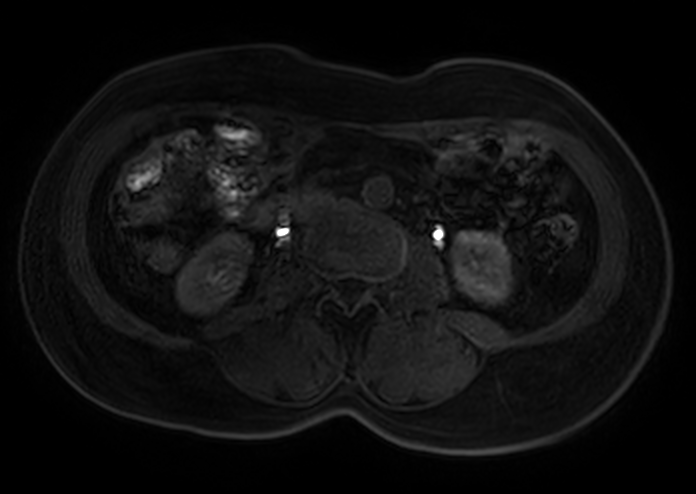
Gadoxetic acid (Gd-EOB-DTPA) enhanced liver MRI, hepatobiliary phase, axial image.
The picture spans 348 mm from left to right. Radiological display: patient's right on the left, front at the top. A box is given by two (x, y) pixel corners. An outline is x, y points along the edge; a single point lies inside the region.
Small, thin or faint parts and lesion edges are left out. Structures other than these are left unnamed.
Right back muscle group (paraspinal): outline (300, 304) (305, 304) (310, 318) (327, 324) (329, 333) (337, 340) (339, 369) (333, 381) (307, 399) (294, 399) (285, 391) (273, 399) (258, 399) (236, 387) (226, 373) (226, 346) (264, 316) (293, 316). The left back muscle group (paraspinal) lies at outline (420, 316) (435, 316) (456, 336) (465, 338) (475, 350) (475, 365) (447, 393) (433, 399) (414, 397) (405, 403) (392, 403) (378, 393) (375, 379) (364, 379) (362, 375) (370, 330) (382, 320).